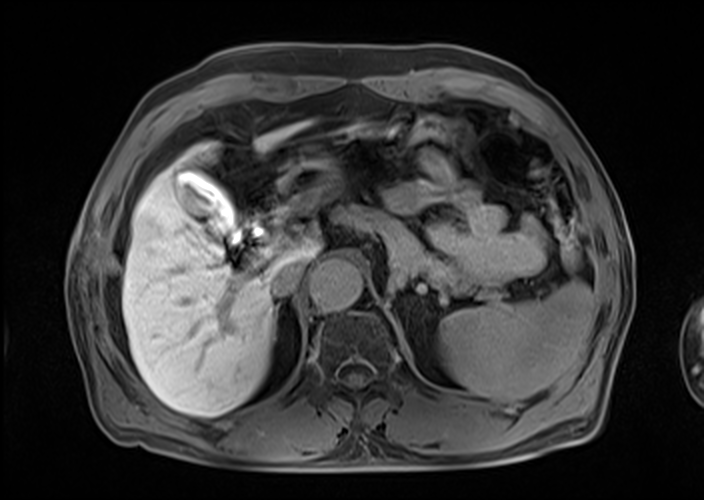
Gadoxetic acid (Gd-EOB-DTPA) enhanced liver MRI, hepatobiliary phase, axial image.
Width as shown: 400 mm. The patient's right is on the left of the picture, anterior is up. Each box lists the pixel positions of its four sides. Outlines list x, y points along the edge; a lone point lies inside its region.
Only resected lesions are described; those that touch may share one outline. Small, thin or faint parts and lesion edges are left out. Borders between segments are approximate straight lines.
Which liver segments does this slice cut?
Segments I, III, IV, V and VI.
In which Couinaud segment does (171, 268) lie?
Segment V.